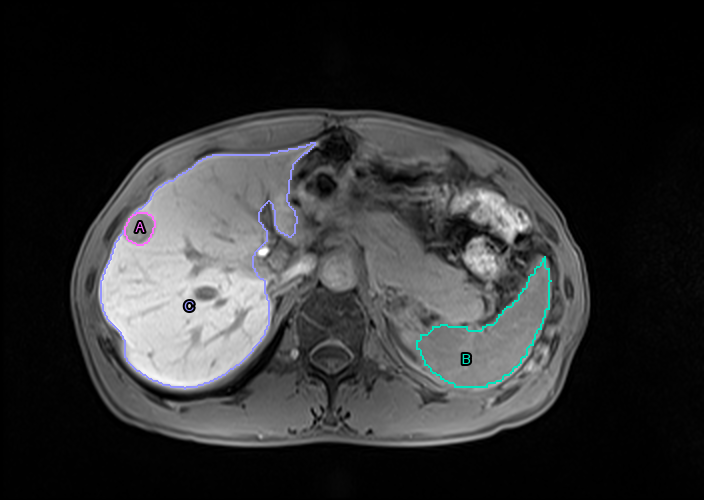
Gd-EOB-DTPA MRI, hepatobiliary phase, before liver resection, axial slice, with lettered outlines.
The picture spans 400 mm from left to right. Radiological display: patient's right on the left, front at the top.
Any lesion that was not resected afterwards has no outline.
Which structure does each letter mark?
A: focal liver lesion (later resected)
B: spleen
C: liver